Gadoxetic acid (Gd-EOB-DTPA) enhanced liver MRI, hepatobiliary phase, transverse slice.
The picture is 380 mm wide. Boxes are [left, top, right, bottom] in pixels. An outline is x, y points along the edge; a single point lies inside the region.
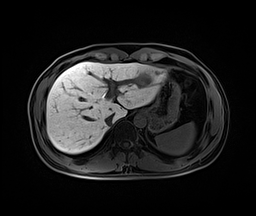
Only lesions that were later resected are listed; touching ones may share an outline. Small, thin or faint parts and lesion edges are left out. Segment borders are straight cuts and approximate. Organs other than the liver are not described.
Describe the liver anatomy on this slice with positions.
Segment I: (118, 111). Segment III lies at (149, 79). Segment IV lies at (91, 75). Segment VII lies at (73, 135). Segment VIII lies at (67, 98). Focal liver lesion 1 is seen at [136, 72, 151, 88], in segment III, longest diameter 27 mm here, darker than the surrounding parenchyma. Focal liver lesion 2 occupies [155, 71, 159, 74], lying in segment III, longest diameter 8 mm here, hypointense to the surrounding liver.